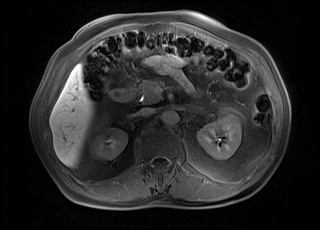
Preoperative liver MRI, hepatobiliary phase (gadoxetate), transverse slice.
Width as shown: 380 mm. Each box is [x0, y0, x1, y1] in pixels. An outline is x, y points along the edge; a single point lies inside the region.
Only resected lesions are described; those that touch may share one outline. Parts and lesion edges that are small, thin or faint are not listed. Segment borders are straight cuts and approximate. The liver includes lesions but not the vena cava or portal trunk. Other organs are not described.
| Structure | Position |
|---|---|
| liver | outline 78,63 80,64 81,81 91,104 92,112 84,133 77,160 72,166 69,166 58,157 55,151 53,135 50,126 50,117 71,72 |
| right paraspinal muscle group | outline 138,174 142,176 143,180 146,177 151,177 156,182 154,187 149,188 150,195 147,197 133,199 107,199 97,196 90,191 91,188 116,186 128,178 |
| left paraspinal muscle group | outline 180,173 194,177 202,184 225,189 227,193 220,197 207,199 172,197 168,193 170,186 164,182 167,176 170,176 175,181 |
No resected lesion lies on this slice.